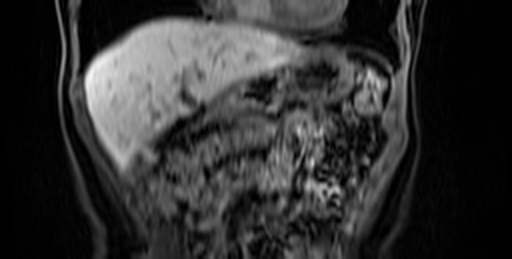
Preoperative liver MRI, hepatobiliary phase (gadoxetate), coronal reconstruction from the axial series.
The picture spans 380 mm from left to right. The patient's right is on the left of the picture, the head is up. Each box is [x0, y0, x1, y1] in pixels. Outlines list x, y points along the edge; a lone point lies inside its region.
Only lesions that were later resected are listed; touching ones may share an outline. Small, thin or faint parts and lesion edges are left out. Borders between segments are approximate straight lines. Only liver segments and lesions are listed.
{"segment 2": "[208, 24, 307, 68]", "segment 3": "outline 202,69 267,69 267,71 257,72 246,80 235,80 232,84 227,84 224,88 221,88 214,96 209,96 206,100 197,100 192,94", "segment 4": "outline 161,16 180,16 194,24 214,24 215,39 207,68 197,74 191,96 188,92 183,94 187,112 135,149 132,82 142,51 144,25", "segment 5": "[90, 109, 135, 165]", "segment 8": "outline 141,24 143,39 131,82 131,108 90,108 86,95 86,74 94,57 98,57 104,49 110,49 117,40 123,40", "focal liver lesion": "[150, 105, 159, 120]; located in segment 4; longest diameter 12 mm here; darker than the surrounding parenchyma"}